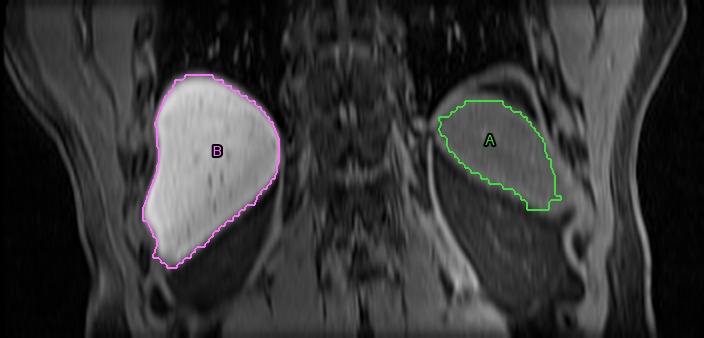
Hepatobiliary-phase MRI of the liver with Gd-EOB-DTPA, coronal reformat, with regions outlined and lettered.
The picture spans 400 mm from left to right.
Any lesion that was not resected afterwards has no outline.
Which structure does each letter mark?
A: spleen
B: liver